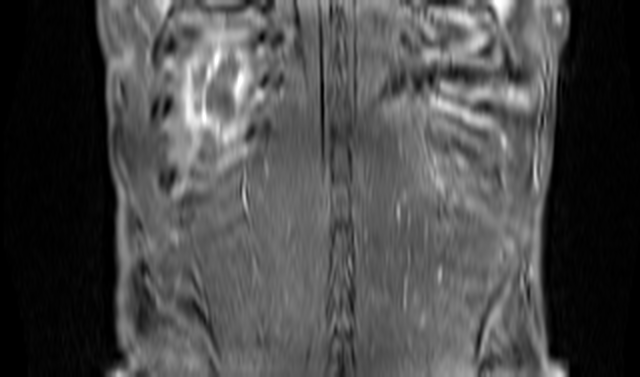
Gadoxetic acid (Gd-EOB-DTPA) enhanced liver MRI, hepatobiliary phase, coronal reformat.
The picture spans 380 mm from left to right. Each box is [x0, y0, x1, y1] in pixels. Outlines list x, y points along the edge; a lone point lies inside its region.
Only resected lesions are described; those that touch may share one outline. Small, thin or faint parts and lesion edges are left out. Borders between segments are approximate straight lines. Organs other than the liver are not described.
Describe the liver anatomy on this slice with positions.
Segment 7 lies at (215, 97).